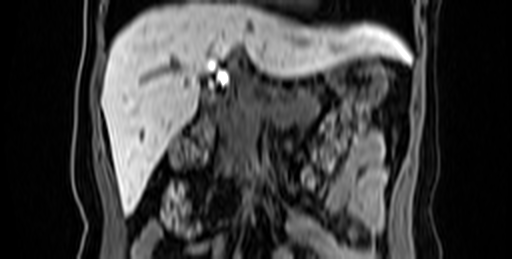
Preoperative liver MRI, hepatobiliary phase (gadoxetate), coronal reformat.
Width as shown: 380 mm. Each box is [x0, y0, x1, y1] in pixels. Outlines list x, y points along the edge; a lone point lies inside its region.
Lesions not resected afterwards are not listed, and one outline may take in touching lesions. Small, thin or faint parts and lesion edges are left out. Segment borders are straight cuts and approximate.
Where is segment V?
Outline 106,73 195,73 199,86 197,104 191,120 187,120 169,138 133,209 129,209 127,213 120,197 110,134 102,108.
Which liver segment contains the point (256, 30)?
Segment II.
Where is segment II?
Outline 236,4 258,8 268,16 278,16 280,20 290,20 292,24 308,24 310,28 349,28 351,24 363,24 368,20 370,24 382,24 384,28 394,32 403,47 239,48 236,43.
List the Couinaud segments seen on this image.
Segments II, III, IV, V and VIII.
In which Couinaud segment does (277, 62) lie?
Segment III.